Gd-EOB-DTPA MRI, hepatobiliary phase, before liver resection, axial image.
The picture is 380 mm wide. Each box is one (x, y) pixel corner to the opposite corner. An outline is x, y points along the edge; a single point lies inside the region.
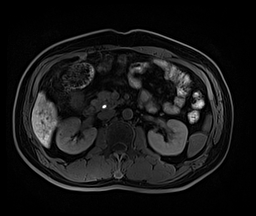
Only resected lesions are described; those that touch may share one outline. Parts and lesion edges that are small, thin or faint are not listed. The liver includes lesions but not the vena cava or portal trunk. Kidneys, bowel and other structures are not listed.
The liver lies at outline 39,93 43,94 45,99 51,103 55,110 56,123 51,131 47,146 45,146 40,141 34,131 32,124 32,112. The spleen is seen at outline 198,133 202,133 205,135 205,141 194,154 193,154 191,156 189,156 188,155 189,153 188,150 189,149 189,144 190,143 190,138 194,134 197,134 and outline 209,115 211,116 211,122 210,123 210,126 207,130 205,130 204,129 204,124 206,121 207,117. The right paraspinal muscle group (erector spinae) occupies outline 94,156 104,156 105,161 109,157 111,157 114,160 115,169 110,172 110,177 101,177 94,180 81,180 72,177 67,173 67,168 74,163 78,161 87,162. The left paraspinal muscle group (erector spinae) lies at outline 137,156 149,156 164,166 171,165 175,169 175,172 173,176 159,181 147,181 144,179 128,178 124,173 122,172 123,163 126,160 132,160 132,163 134,164.